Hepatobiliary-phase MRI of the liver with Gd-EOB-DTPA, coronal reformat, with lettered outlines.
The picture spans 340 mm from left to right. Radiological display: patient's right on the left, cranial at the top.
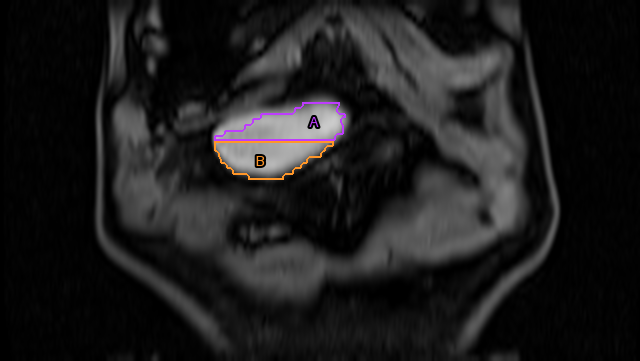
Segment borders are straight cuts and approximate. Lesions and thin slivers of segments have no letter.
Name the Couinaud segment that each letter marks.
A: segment II (left lateral section, superior)
B: segment III (left lateral section, inferior)